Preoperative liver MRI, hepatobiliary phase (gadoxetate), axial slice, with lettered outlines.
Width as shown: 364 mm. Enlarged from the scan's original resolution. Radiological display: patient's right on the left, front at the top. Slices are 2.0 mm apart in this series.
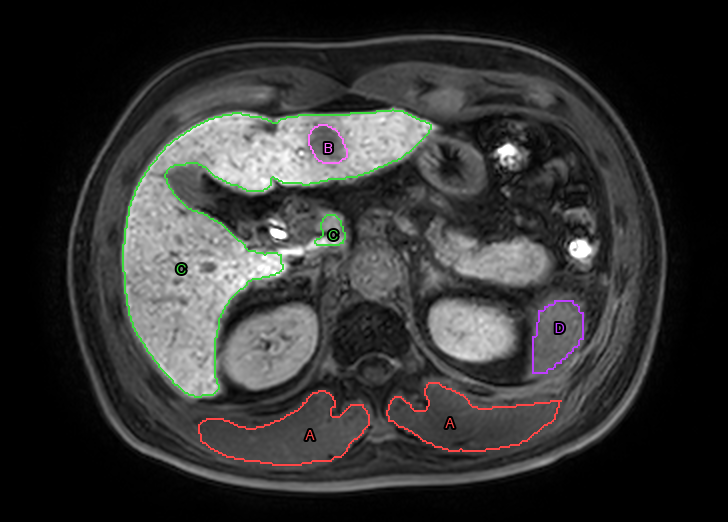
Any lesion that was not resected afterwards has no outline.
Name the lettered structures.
A: paraspinal muscle group (erector spinae)
B: liver lesion (later resected)
C: liver
D: spleen